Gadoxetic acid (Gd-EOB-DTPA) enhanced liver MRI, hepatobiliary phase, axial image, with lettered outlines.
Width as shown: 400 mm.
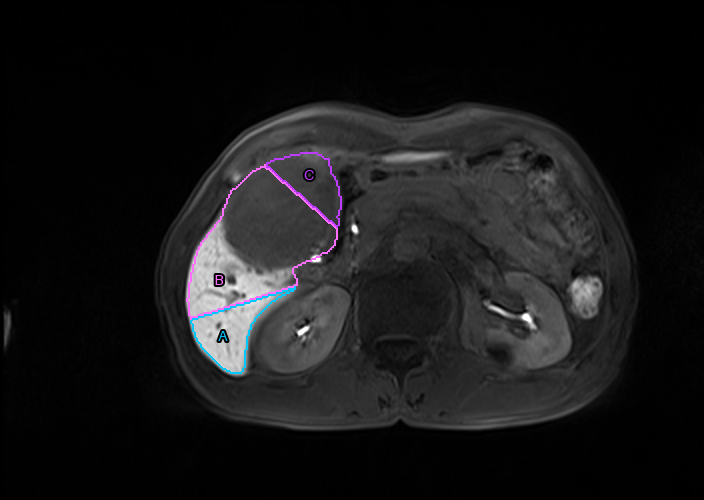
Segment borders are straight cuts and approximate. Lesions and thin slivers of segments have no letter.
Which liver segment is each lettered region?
A: segment 6
B: segment 5
C: segment 4